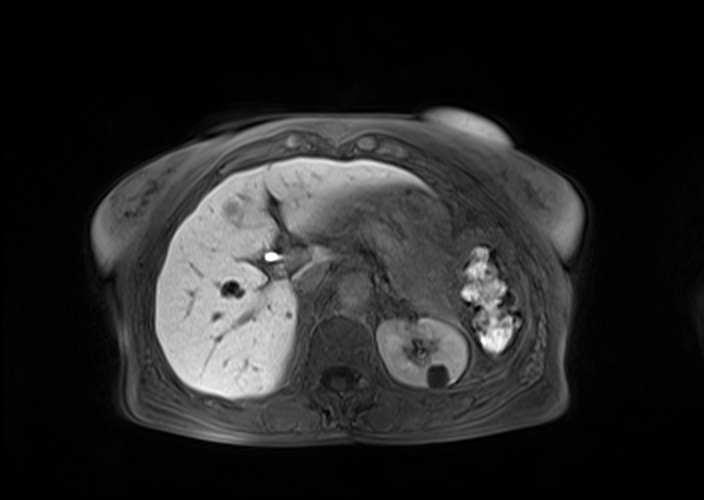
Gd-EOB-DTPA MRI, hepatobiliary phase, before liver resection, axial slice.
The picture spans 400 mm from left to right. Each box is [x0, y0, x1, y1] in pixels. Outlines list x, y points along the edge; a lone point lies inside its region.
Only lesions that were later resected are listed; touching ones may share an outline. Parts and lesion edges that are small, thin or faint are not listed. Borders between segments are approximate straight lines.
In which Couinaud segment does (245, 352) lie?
Segment VI.
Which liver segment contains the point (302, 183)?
Segment III.
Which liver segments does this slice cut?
Segments III, IV, V and VI.